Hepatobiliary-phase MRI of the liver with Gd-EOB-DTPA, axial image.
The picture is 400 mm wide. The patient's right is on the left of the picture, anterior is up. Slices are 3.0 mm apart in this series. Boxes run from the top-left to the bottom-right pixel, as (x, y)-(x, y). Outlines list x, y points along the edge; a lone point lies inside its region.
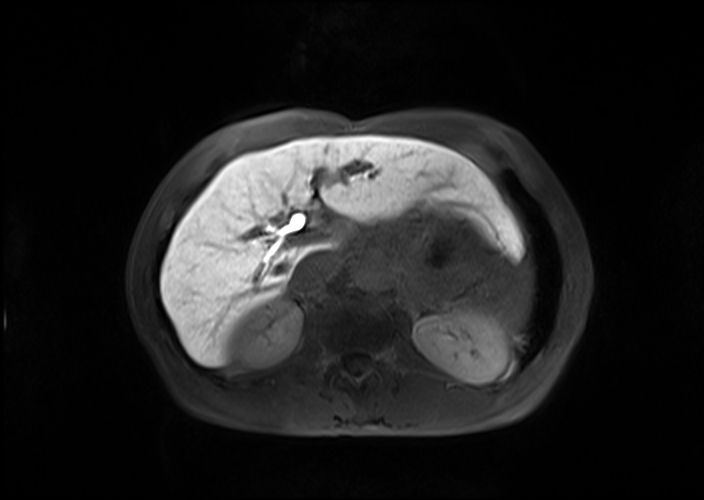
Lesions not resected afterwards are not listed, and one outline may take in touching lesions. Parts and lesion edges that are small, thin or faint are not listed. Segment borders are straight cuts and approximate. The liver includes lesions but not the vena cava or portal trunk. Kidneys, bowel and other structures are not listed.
Liver: outline (346, 134) (413, 138) (463, 154) (513, 212) (523, 255) (514, 261) (469, 217) (435, 201) (385, 219) (344, 217) (318, 193) (328, 159) (309, 180) (309, 201) (286, 209) (263, 231) (303, 248) (331, 230) (341, 234) (339, 245) (310, 249) (275, 295) (233, 322) (223, 365) (196, 361) (160, 291) (182, 218) (230, 160). The spleen occupies outline (520, 268) (527, 268) (533, 278) (531, 307) (521, 325) (500, 321) (487, 311) (476, 309) (473, 303) (466, 303) (466, 296) (478, 286). Right paraspinal muscle group (erector spinae): outline (304, 372) (319, 382) (315, 391) (322, 402) (329, 402) (334, 392) (343, 392) (353, 406) (353, 415) (345, 421) (332, 417) (337, 422) (335, 425) (270, 423) (232, 413) (220, 397) (257, 390) (283, 382) (286, 376). The left paraspinal muscle group (erector spinae) occupies outline (408, 368) (437, 376) (442, 390) (465, 386) (468, 390) (481, 392) (489, 400) (491, 411) (475, 423) (457, 427) (390, 425) (379, 415) (372, 419) (364, 411) (364, 400) (376, 388) (387, 390) (395, 398) (398, 395) (396, 388).